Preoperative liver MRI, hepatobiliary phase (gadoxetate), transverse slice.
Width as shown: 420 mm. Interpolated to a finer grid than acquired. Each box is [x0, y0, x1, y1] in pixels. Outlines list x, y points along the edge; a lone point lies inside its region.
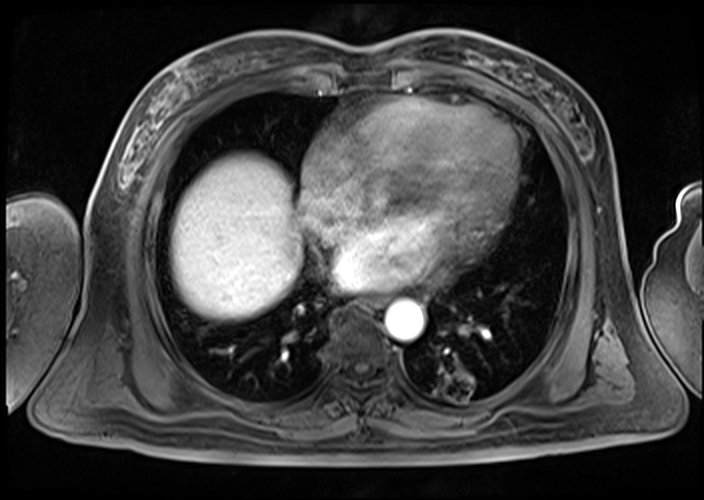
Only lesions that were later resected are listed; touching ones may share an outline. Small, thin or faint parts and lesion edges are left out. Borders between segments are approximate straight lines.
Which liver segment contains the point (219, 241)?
Segment VIII.
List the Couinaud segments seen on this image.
Segments IV, VII and VIII.
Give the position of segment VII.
Outline 278,278 285,279 269,299 241,311 212,311 190,295 194,290.
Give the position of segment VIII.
Outline 204,176 215,180 234,198 267,218 291,238 291,271 287,277 193,291 186,289 176,267 176,222 186,194.